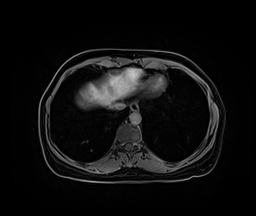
Gd-EOB-DTPA MRI, hepatobiliary phase, before liver resection: 6 axial images, cranial to caudal.
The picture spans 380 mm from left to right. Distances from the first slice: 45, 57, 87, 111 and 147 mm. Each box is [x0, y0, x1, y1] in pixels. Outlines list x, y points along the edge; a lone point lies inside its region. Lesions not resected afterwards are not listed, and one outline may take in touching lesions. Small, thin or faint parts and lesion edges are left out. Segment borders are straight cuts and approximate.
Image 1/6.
Seen here: S2, S4 and S8.
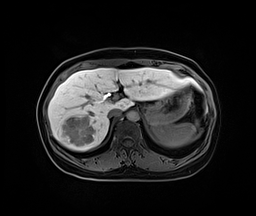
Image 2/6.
Seen here: S1, S3, S4, S7 and S8. Liver lesion at [61, 115, 95, 146], lying in S7, measuring 54 mm on this slice, hypointense to the surrounding liver.
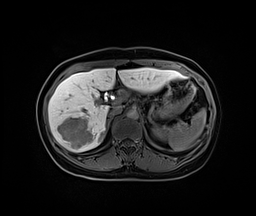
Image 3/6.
Seen here: S3, S4, S5 and S6. Liver lesion at [57, 116, 104, 149], in S6, measuring 72 mm on this slice, darker than the surrounding parenchyma.
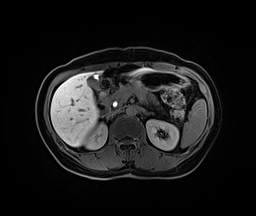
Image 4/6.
Seen here: S3, S5 and S6.
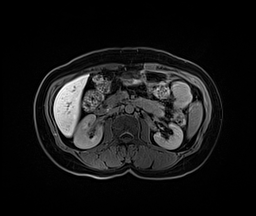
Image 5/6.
Seen here: S5 and S6.
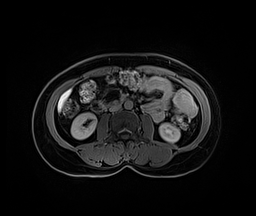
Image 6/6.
Seen here: the liver.
Impression: liver lesion in S6 and S7, up to 72 mm across; later resected.